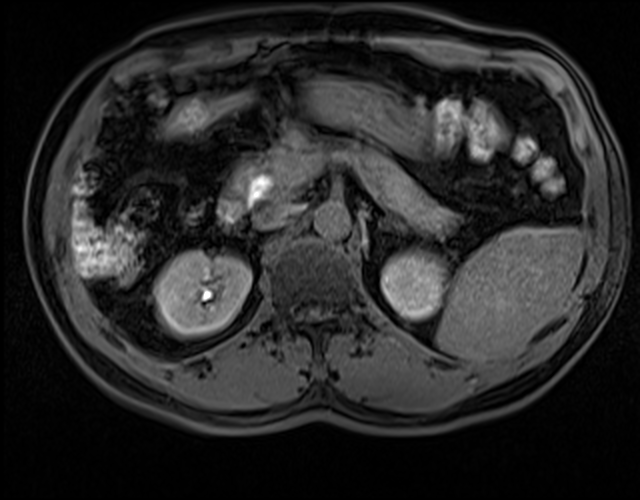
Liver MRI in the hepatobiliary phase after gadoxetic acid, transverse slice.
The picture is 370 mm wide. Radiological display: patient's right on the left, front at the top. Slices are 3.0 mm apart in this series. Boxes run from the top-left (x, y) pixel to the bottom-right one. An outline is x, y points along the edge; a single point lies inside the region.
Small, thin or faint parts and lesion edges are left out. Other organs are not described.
{"spleen": "outline 526,230 575,232 579,236 581,257 573,281 543,317 497,355 462,357 450,353 440,345 440,338 436,336 440,335 440,322 444,312 448,311 452,292 456,291 460,270 488,244", "right back muscle group (paraspinal)": "outline 286,332 290,344 298,336 311,342 311,367 297,372 309,385 298,387 293,399 251,407 218,405 174,387 174,370 205,380 202,370 209,372 212,360 262,336 279,344", "left back muscle group (paraspinal)": "outline 344,332 351,332 360,346 370,336 389,336 405,348 410,360 434,370 477,373 451,397 433,405 396,405 369,397 356,401 336,387 340,372 330,369 324,359 332,338"}